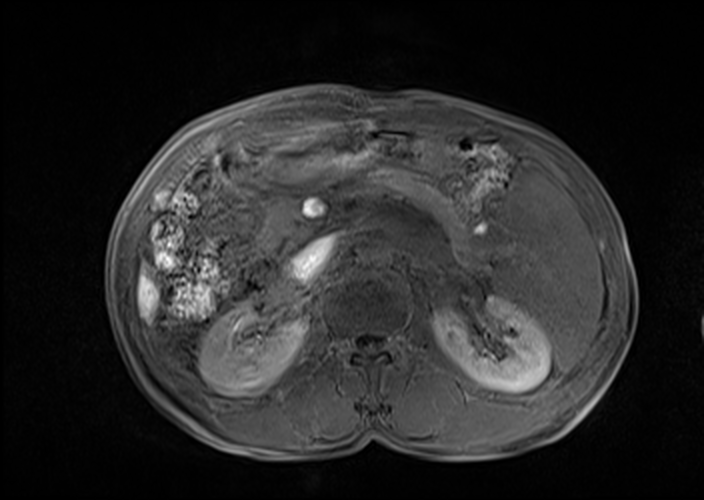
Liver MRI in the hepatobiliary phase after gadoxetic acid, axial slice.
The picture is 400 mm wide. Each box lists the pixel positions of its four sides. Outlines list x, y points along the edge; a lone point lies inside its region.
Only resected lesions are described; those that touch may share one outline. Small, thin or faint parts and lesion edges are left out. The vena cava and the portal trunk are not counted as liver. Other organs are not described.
The liver occupies left=136, top=272, right=159, bottom=325. The spleen lies at left=500, top=170, right=601, bottom=369. The right paraspinal musculature lies at left=214, top=370, right=361, bottom=445. The left paraspinal musculature lies at left=380, top=368, right=527, bottom=443.
No resected lesion lies on this slice.